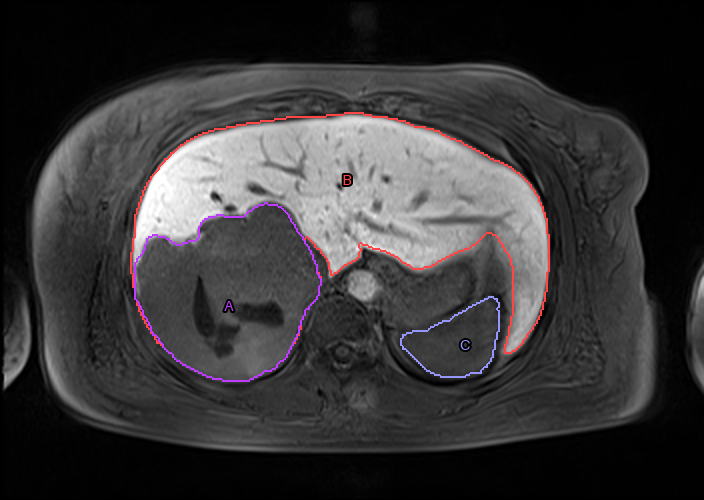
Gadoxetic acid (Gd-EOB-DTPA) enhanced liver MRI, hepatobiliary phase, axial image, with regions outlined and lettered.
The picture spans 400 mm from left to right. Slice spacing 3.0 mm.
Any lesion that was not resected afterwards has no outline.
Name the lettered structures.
A: hepatic lesion (later resected)
B: liver
C: spleen